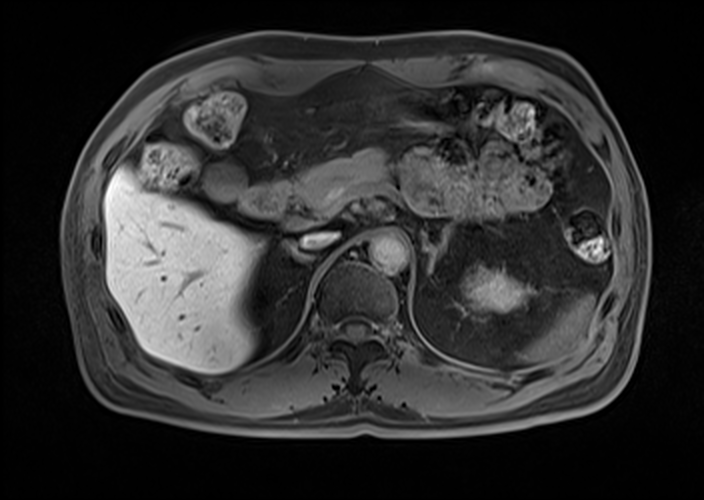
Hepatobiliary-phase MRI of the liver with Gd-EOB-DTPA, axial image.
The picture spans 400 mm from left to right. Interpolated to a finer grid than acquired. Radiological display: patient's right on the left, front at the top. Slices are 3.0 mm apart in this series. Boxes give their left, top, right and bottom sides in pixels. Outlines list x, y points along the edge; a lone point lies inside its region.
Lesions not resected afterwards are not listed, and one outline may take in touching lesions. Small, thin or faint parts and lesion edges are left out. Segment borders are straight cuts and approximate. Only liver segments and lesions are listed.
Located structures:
- Segment 5: (142, 228)
- Segment 6: (191, 316)
This slice passes through no resected lesion.